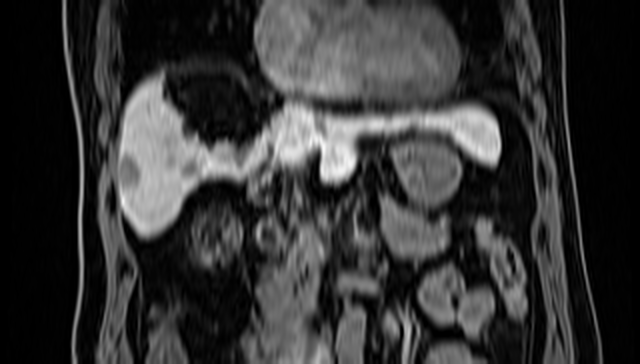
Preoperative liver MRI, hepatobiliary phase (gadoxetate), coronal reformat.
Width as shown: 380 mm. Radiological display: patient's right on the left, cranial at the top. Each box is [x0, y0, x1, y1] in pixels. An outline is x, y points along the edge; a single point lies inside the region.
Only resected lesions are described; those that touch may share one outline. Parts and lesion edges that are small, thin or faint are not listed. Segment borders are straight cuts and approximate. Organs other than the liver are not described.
Couinaud segment II lies at (477, 131). Couinaud segment IV lies at (293, 133). Couinaud segment V lies at (151, 200). Couinaud segment VIII: (153, 138). The lesion occupies [116, 152, 141, 196], in Couinaud segments V and VIII, 28 mm across on this slice, hypointense relative to the liver.